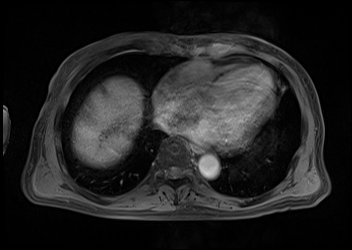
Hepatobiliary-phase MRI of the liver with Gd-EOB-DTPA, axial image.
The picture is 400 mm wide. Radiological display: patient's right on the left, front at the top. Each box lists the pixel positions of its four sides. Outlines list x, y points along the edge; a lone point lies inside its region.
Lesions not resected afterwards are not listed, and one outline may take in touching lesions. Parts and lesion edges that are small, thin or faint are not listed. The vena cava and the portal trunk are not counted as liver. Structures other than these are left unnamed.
The liver lies at left=71, top=77, right=142, bottom=167.